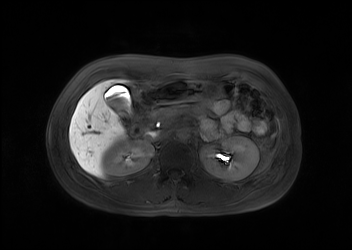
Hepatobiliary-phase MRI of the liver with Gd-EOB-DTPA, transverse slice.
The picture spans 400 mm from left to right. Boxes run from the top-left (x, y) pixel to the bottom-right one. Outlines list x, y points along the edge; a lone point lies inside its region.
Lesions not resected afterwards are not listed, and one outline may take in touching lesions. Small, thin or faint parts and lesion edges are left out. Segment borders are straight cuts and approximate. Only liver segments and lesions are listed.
{"segment 4": "outline 111,79 126,79 129,81 128,81 127,82 116,82 115,83 113,83 110,85 109,81", "segment 5": "outline 105,80 108,80 109,86 103,94 103,99 117,115 119,121 124,128 124,136 113,138 74,153 72,152 69,140 71,118 81,97 87,91", "segment 6": "outline 116,138 121,138 109,146 101,157 101,167 104,178 97,177 87,172 79,164 74,154"}
This slice passes through no resected lesion.